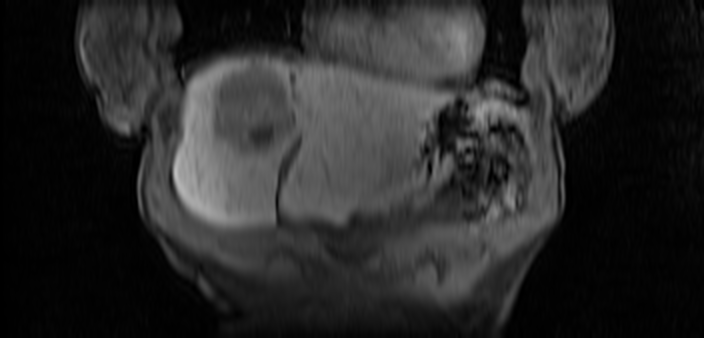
Preoperative liver MRI, hepatobiliary phase (gadoxetate), coronal reconstruction from the axial series.
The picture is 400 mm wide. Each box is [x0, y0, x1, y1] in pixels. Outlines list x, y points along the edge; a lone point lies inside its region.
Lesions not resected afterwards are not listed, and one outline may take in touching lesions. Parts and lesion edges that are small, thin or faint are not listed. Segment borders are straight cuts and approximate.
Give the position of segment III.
Outline 315,126 419,127 421,141 403,149 401,157 387,170 385,183 371,184 365,199 357,202 346,221 323,221 321,216 287,216 280,196 284,194 292,159 298,157 302,146 302,133.
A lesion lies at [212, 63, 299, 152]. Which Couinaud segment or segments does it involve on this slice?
Segment IV.
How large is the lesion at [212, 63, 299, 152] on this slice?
About 56 mm.
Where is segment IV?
Outline 213,63 323,64 323,109 281,159 275,220 260,226 222,226 220,212 200,188 202,165 192,162 190,152 176,152 190,98 184,91 192,88 193,74.
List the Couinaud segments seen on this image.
Segments II, III, IV and V.
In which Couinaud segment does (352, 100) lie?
Segment II.